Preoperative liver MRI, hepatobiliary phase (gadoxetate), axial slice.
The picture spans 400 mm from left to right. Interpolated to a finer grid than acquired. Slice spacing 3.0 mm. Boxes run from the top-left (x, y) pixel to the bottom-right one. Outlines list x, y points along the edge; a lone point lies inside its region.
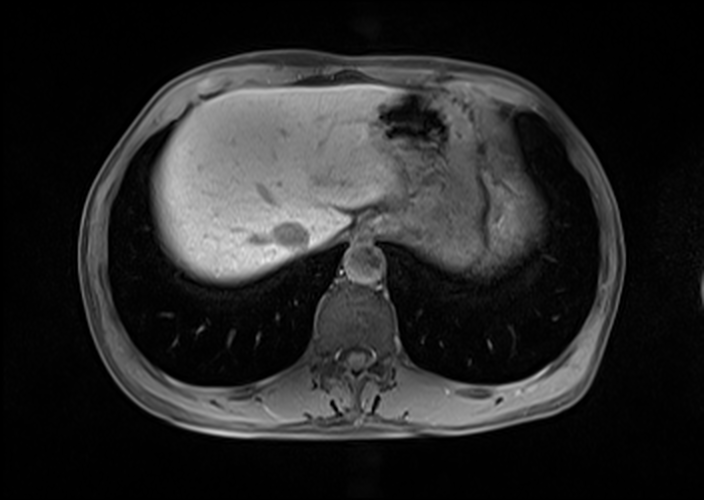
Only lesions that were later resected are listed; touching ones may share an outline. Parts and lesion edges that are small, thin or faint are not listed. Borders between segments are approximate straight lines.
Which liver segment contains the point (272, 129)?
Segment IV.
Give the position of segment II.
Outline 346,84 397,88 389,101 380,105 373,117 367,118 373,151 397,172 397,177 389,189 371,201 364,201 361,207 338,207 331,201 314,201 314,88.
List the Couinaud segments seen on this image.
Segments I, II, IV, VII and VIII.
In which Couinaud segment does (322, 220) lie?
Segment I.